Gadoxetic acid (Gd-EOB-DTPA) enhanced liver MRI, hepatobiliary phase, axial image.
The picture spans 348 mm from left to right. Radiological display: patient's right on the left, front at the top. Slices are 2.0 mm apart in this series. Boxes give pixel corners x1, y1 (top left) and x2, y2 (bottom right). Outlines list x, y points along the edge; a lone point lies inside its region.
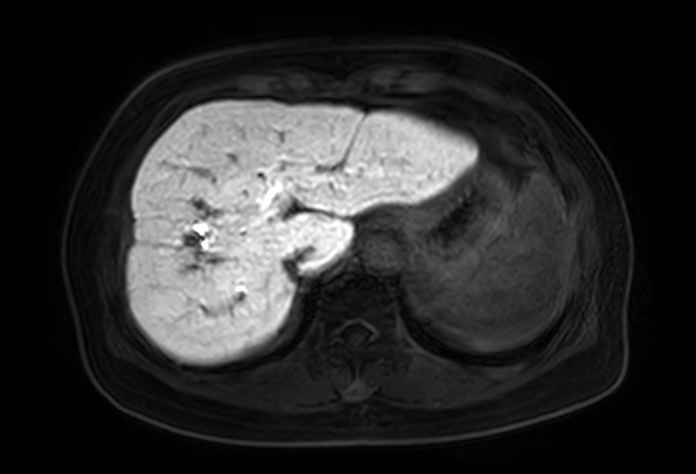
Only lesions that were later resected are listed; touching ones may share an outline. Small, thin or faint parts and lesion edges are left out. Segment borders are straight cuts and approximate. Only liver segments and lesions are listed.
Findings:
- S1: (327, 237)
- S2: (346, 162)
- S4: (240, 155)
- S7: (201, 308)
- S8: (166, 225)
No resected lesion lies on this slice.